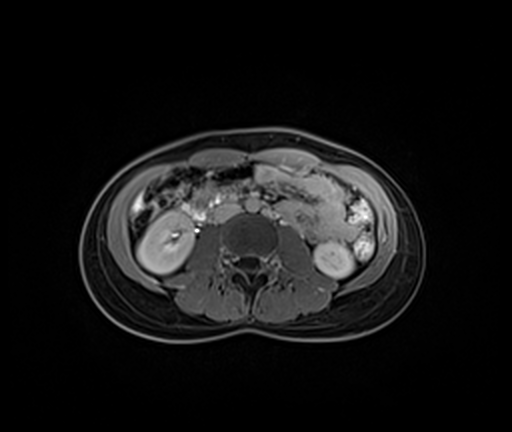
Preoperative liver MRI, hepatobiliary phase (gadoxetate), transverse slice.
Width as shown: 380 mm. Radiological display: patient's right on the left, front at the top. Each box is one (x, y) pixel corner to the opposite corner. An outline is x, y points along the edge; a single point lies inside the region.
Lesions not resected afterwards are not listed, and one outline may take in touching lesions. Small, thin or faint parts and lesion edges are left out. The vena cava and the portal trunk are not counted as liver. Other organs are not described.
Right paraspinal musculature: (176, 282) to (245, 321). The left paraspinal musculature occupies (256, 284) to (331, 321).
No lesion that was later resected is cut by this slice.